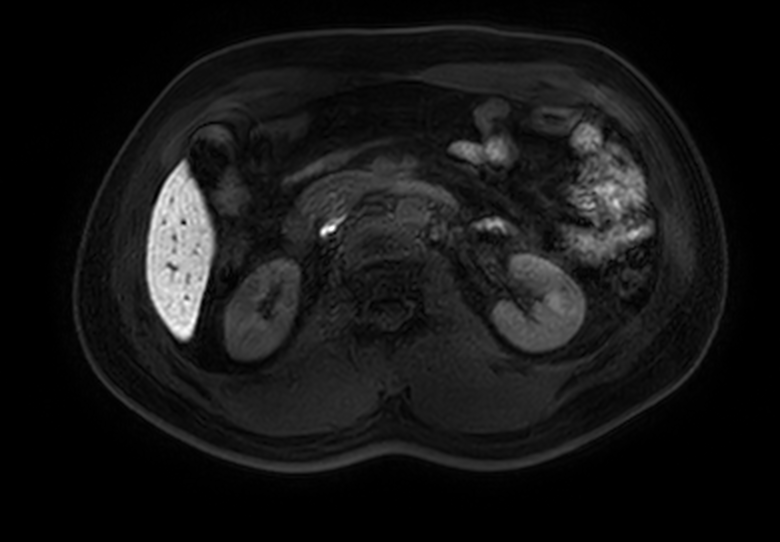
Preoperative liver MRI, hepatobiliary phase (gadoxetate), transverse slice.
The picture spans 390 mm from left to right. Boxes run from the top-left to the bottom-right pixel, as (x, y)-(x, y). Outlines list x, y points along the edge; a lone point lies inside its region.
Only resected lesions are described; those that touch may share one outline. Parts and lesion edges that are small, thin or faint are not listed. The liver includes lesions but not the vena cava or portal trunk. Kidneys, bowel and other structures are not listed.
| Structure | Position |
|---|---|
| liver | outline (172, 166) (179, 166) (195, 180) (213, 226) (209, 275) (199, 296) (193, 335) (185, 343) (170, 335) (160, 319) (150, 301) (146, 277) (150, 220) (160, 186) |
| right paraspinal musculature | outline (338, 338) (373, 344) (389, 358) (393, 383) (373, 402) (369, 415) (313, 435) (280, 435) (252, 427) (234, 413) (228, 401) (232, 394) (273, 380) |
| left paraspinal musculature | outline (426, 336) (447, 336) (467, 342) (484, 356) (549, 384) (553, 397) (529, 425) (517, 429) (458, 431) (436, 423) (420, 411) (410, 388) (400, 383) (400, 356) |
No resected lesion lies on this slice.